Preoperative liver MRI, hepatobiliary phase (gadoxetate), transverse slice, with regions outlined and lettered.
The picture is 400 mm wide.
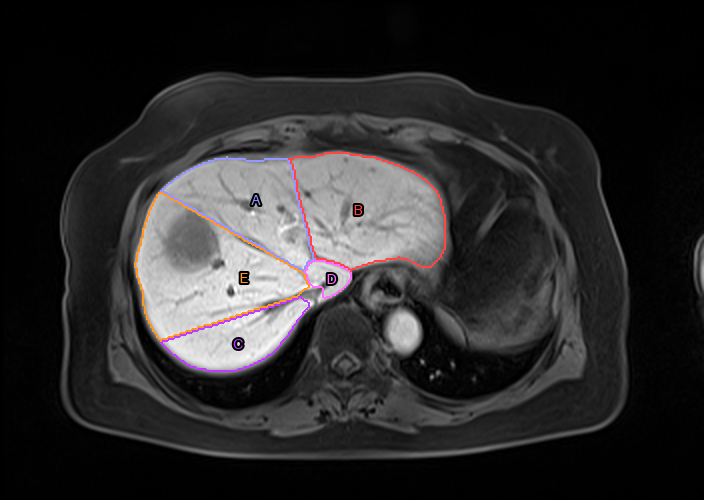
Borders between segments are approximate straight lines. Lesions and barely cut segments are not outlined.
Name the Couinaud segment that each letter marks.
A: segment IV (left medial section)
B: segment II (left lateral section, superior)
C: segment VII (right posterior section, superior)
D: segment I (caudate lobe)
E: segment VIII (right anterior section, superior)